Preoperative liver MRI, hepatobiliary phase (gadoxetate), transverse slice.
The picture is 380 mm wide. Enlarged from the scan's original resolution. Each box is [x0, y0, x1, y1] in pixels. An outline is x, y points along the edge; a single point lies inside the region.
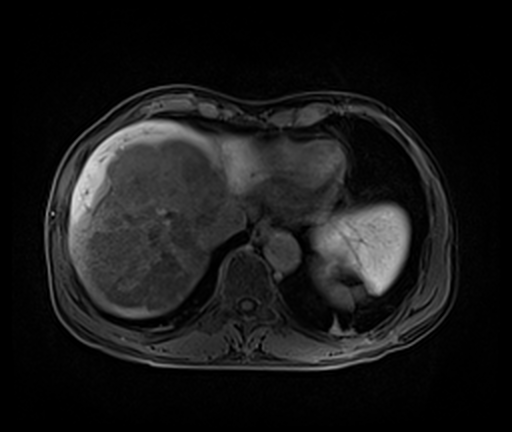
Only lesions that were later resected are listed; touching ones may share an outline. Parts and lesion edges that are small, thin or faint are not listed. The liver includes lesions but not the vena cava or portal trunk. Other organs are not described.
Located structures:
- Liver: [68, 122, 261, 317] and [310, 204, 407, 295]
- Spleen: [328, 284, 353, 307]
- Focal liver lesion: [82, 142, 231, 309]; longest diameter 133 mm here; darker than the surrounding parenchyma